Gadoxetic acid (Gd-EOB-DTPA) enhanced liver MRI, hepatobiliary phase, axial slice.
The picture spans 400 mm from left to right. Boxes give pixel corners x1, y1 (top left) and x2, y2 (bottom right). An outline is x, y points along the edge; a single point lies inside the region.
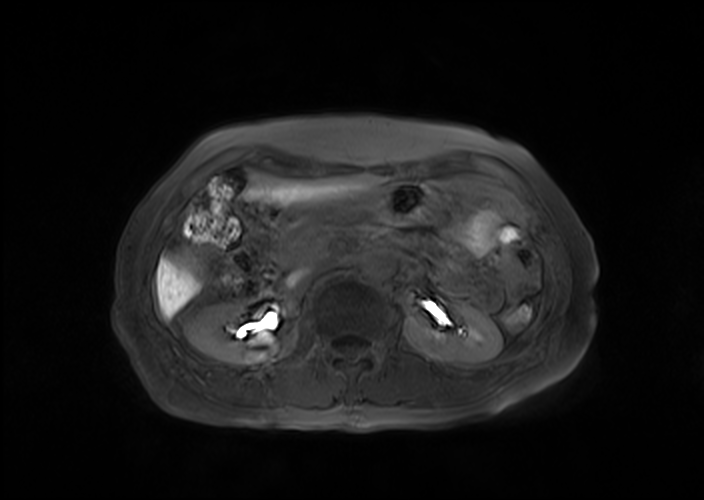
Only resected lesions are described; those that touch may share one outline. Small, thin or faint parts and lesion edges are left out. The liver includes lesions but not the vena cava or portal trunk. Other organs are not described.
The liver occupies box x1=158 y1=262 x2=195 y2=313 and point (293, 194). The right paraspinal muscle group lies at (294, 383). The left paraspinal muscle group lies at (406, 379).
No resected lesion lies on this slice.